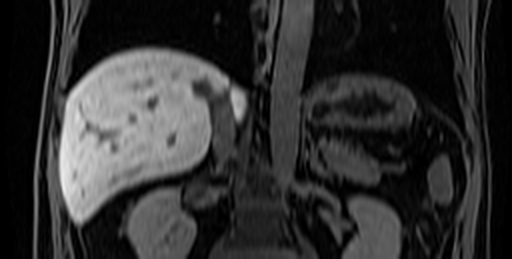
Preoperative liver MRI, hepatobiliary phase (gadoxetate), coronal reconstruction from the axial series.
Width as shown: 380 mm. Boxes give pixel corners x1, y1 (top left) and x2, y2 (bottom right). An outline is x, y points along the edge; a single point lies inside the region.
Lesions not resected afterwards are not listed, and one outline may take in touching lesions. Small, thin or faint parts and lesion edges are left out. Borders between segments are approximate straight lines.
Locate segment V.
Outline 64,121 203,121 207,148 203,156 186,169 155,173 152,177 143,177 140,181 121,185 109,197 105,197 88,218 77,222 72,217 64,197 60,176 60,146.
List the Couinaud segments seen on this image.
Segments I, V, VII and VIII.
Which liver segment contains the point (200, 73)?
Segment VII.
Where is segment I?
(239, 99).